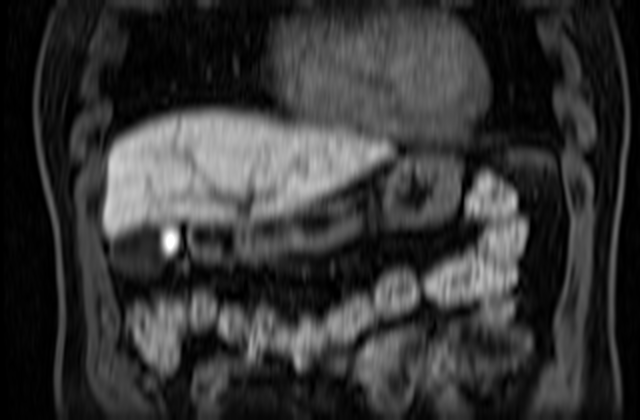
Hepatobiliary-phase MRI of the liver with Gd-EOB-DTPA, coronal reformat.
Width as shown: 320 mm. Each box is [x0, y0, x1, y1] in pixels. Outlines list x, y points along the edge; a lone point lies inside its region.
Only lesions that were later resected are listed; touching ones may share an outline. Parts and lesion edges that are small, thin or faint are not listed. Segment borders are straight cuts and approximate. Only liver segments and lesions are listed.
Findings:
- Couinaud segment II: outline 287,126 336,126 339,133 382,133 389,152 384,160 375,160 372,167 365,167 362,174 353,174 350,181 343,181 340,188 329,188 326,195 260,195 260,189 276,173 286,145
- Couinaud segment III: [252, 196, 313, 216]
- Couinaud segment IV: [104, 112, 285, 230]
This slice passes through no resected lesion.